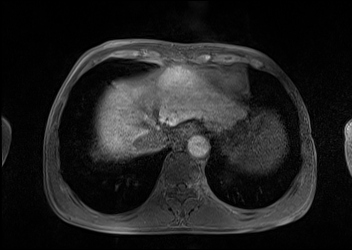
Preoperative liver MRI, hepatobiliary phase (gadoxetate), axial slice.
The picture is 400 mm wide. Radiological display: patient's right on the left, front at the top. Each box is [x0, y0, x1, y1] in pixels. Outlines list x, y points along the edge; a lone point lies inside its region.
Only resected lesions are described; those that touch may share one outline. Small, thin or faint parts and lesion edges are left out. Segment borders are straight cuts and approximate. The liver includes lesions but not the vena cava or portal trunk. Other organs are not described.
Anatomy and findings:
- Liver: [96, 66, 245, 149]
- Spleen: [241, 129, 280, 168]
This slice passes through no resected lesion.